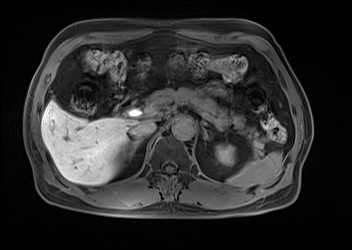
Gadoxetic acid (Gd-EOB-DTPA) enhanced liver MRI, hepatobiliary phase, axial image.
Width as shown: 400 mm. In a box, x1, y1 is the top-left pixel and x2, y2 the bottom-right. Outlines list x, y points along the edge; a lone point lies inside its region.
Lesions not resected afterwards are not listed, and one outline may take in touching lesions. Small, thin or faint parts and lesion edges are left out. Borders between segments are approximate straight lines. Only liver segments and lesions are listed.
Couinaud segment V: (61, 132). Couinaud segment VI is seen at (92, 167).